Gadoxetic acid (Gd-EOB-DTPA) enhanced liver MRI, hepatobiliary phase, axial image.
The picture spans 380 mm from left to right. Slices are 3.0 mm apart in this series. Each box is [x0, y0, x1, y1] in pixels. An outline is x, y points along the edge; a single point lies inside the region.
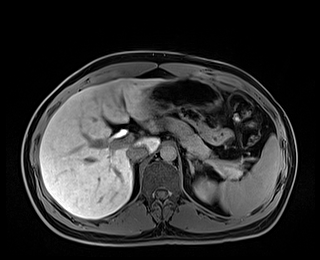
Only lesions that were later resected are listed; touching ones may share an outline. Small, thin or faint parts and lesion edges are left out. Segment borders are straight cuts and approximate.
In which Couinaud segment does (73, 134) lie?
S8.
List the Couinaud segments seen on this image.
S1, S3, S4, S7 and S8.
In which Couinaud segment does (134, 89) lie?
S3.
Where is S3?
Outline 128,78 159,78 164,80 145,89 142,101 145,118 142,121 133,117 127,110 122,79.